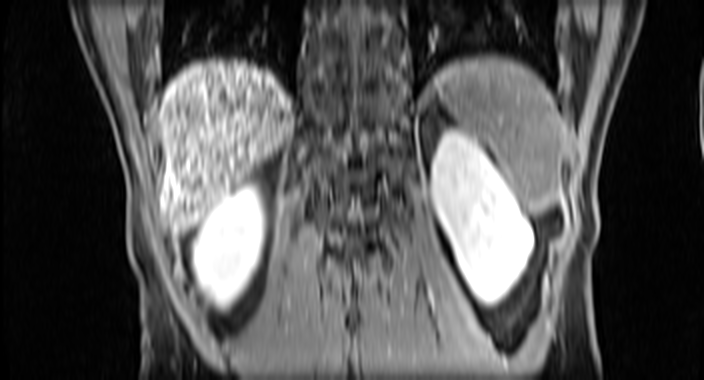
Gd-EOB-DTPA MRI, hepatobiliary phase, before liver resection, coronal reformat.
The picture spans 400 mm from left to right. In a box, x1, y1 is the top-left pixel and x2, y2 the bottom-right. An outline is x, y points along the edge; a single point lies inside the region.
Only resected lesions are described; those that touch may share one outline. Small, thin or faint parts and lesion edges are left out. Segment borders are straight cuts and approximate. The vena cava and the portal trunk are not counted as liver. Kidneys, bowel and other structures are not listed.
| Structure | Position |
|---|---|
| liver | x1=160 y1=58 x2=291 y2=215 |
| spleen | x1=438 y1=58 x2=557 y2=215 |